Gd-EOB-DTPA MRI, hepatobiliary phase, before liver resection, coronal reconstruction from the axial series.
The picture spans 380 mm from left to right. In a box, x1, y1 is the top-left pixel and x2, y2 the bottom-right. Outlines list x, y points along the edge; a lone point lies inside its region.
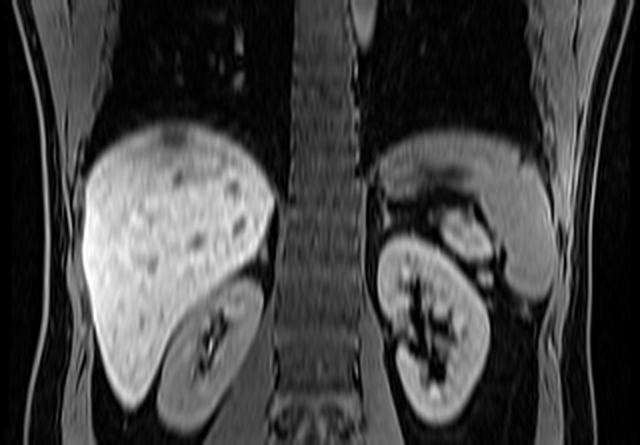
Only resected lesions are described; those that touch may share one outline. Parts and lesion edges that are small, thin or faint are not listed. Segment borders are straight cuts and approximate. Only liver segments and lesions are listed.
{"segment VI (right posterior section, inferior)": "outline 84,238 259,238 259,241 252,257 211,287 205,297 199,297 185,309 171,330 143,398 138,404 123,404 108,377 98,342 84,266", "segment VII (right posterior section, superior)": "outline 159,121 192,121 194,126 206,126 208,131 218,131 221,137 227,137 229,142 235,142 247,153 265,178 273,198 260,237 84,237 86,188 96,163 131,131 157,126", "hepatic lesion": "outline 159,121 188,121 189,122 191,130 189,130 187,132 187,140 185,142 185,145 181,147 180,151 171,151 169,146 161,146 160,145 162,137 160,135 160,127 158,125; lying in segment VII; longest diameter 22 mm here; darker than the surrounding parenchyma"}